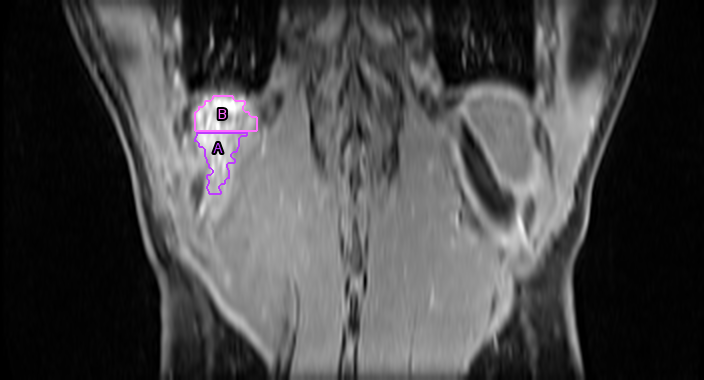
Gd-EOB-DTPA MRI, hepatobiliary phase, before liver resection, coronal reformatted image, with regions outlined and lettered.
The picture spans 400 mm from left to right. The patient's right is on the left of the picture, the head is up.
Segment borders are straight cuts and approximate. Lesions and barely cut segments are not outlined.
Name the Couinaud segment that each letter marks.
A: segment VI
B: segment VII